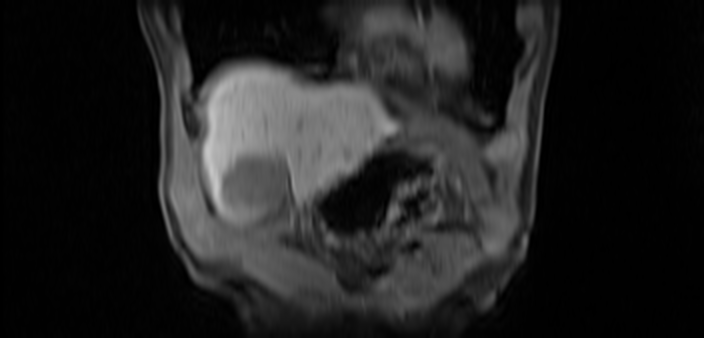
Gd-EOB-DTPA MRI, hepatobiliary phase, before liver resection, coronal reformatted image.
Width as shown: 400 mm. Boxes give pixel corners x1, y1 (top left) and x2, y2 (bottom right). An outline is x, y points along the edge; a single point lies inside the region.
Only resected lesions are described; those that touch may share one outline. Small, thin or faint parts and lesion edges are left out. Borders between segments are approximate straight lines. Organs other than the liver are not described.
Segment II is seen at outline 336,85 341,90 368,90 375,96 379,110 308,110 316,90 334,90. Segment III lies at outline 308,111 380,111 387,122 387,135 378,147 369,149 358,168 345,173 336,184 319,189 310,205 295,205 292,175 282,154 288,133. Segment IV lies at outline 233,63 276,63 299,90 315,90 307,114 275,154 287,169 289,194 263,220 281,225 258,237 216,225 222,217 206,183 202,149 212,128 204,107 216,75. The liver lesion is seen at outline 239,153 272,153 279,159 289,170 289,194 284,200 279,200 276,205 229,205 226,209 218,194 220,180, in segment IV, 43 mm across on this slice, hypointense to the surrounding liver.